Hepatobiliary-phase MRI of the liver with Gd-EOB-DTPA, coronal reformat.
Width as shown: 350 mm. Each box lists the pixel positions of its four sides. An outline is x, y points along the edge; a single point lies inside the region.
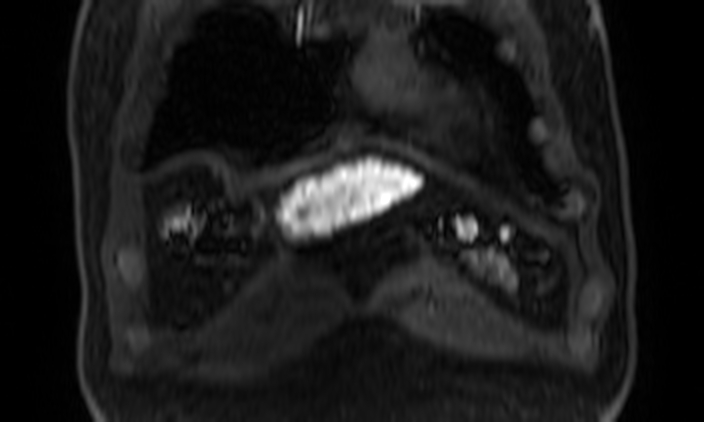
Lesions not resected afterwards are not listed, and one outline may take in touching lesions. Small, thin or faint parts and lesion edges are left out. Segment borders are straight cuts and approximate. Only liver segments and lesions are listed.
{"Couinaud segment III": "outline (363, 164) (407, 169) (417, 178) (417, 187) (372, 216) (333, 224) (326, 232) (293, 236) (284, 227) (280, 210) (299, 185) (330, 177) (336, 169) (346, 169) (348, 165)"}
No lesion that was later resected is cut by this slice.